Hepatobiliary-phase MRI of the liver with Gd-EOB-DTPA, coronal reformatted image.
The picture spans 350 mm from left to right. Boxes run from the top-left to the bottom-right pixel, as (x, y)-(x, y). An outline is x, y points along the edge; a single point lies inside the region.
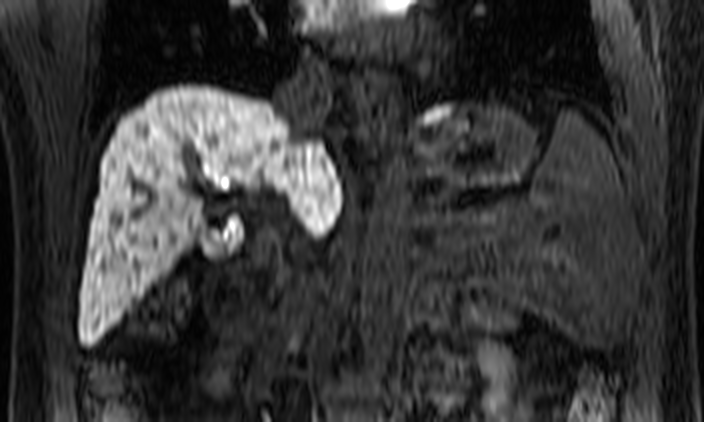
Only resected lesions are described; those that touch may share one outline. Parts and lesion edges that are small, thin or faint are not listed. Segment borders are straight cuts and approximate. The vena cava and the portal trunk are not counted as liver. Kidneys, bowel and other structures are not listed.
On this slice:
- Liver: outline (177, 84) (262, 100) (283, 121) (290, 152) (319, 141) (341, 207) (331, 227) (313, 236) (274, 180) (189, 184) (191, 215) (205, 219) (169, 258) (177, 272) (149, 280) (141, 300) (111, 322) (115, 328) (84, 348) (78, 306) (104, 153) (124, 117)
- Spleen: (526, 113)-(635, 345)
No lesion that was later resected is cut by this slice.